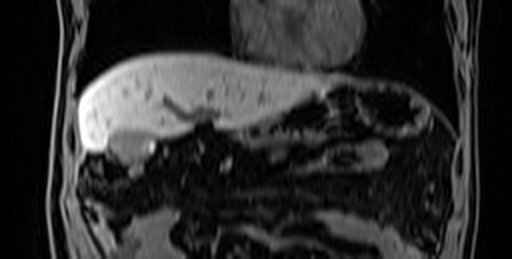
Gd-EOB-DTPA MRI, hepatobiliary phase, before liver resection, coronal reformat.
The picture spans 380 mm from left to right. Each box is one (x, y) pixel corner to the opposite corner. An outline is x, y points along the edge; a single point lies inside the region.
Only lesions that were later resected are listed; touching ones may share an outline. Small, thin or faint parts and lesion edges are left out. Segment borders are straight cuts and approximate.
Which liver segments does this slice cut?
Segments II, III, IV, V and VIII.
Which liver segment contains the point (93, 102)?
Segment VIII.
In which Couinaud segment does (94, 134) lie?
Segment V.